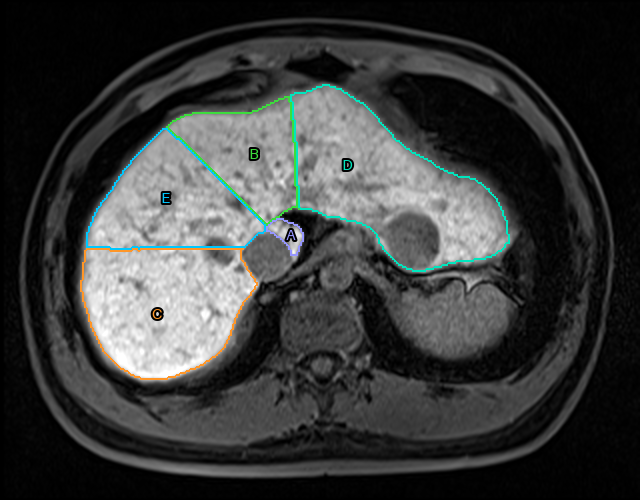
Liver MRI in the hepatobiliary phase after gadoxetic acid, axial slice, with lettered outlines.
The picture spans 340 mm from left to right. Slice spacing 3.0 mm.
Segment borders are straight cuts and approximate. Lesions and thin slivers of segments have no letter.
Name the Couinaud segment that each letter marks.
A: segment I (caudate lobe)
B: segment IV (left medial section)
C: segment VII (right posterior section, superior)
D: segment II (left lateral section, superior)
E: segment VIII (right anterior section, superior)